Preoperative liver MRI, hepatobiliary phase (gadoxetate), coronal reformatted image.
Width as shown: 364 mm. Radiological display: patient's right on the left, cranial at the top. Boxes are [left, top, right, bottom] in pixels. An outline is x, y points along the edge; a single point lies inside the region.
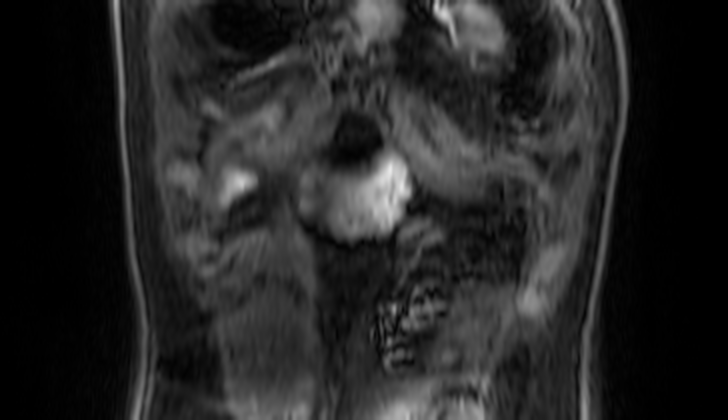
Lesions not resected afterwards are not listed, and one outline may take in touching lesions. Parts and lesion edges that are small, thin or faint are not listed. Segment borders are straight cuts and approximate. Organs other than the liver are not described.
Segment III occupies [334, 160, 409, 231].